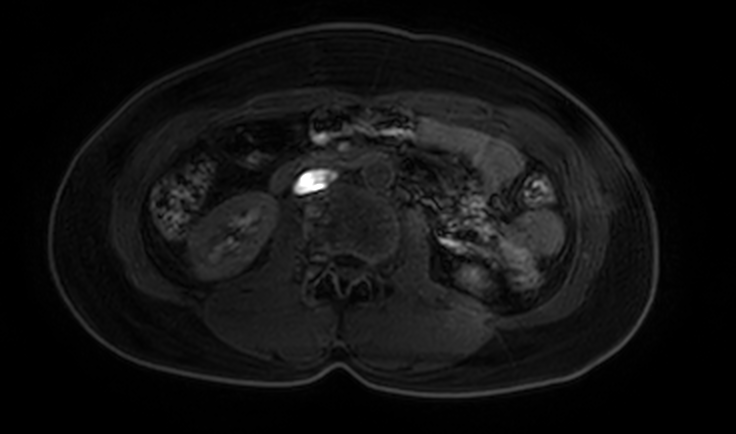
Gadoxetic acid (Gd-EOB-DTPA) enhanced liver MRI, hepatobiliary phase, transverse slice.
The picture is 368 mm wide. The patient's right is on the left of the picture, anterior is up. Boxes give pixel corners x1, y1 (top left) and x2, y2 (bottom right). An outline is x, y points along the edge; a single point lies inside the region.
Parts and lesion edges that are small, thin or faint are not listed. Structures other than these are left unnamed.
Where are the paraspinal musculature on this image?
The right paraspinal musculature occupies x1=206 y1=284 x2=335 y2=361. The left paraspinal musculature lies at x1=346 y1=294 x2=491 y2=369.